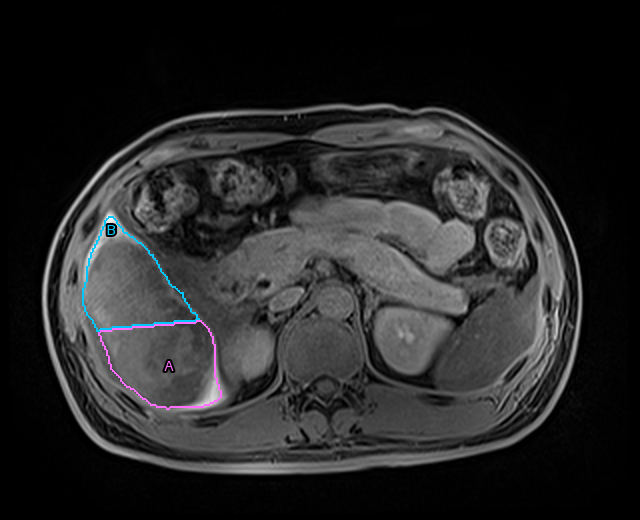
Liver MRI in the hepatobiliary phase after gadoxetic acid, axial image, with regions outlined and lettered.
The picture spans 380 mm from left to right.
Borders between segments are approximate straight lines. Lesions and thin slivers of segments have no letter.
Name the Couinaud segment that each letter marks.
A: segment 6
B: segment 5